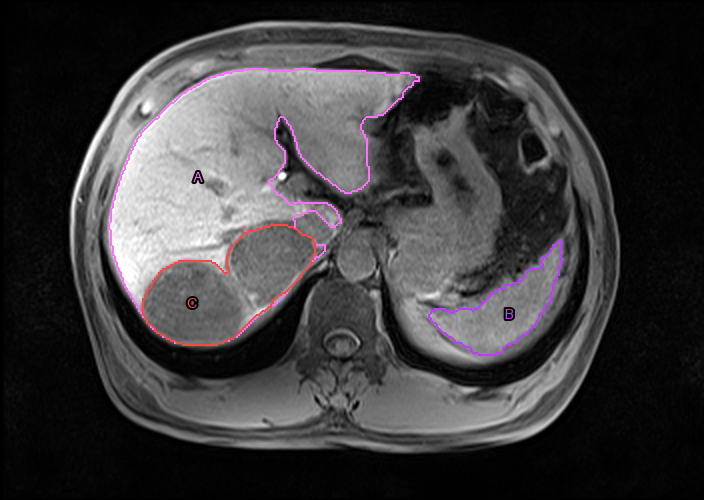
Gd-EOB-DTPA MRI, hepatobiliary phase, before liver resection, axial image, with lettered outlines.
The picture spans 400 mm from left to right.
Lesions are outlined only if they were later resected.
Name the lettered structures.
A: liver
B: spleen
C: hepatic lesion (later resected)